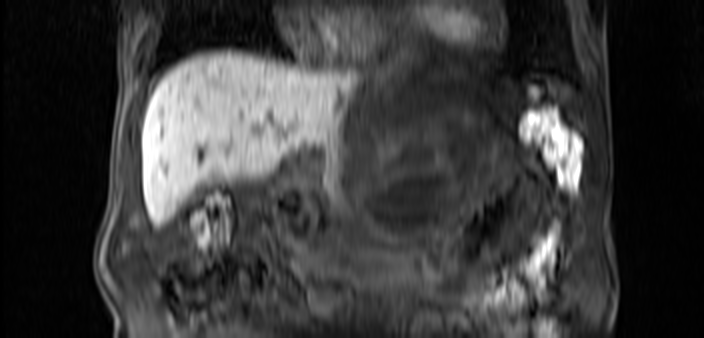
Hepatobiliary-phase MRI of the liver with Gd-EOB-DTPA, coronal reformat.
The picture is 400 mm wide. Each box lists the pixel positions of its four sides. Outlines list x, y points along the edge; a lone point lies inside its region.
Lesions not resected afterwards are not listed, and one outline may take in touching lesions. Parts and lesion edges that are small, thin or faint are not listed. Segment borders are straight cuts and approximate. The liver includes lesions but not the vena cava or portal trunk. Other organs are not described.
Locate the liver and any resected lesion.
The liver lies at outline (193, 53) (240, 53) (288, 63) (297, 74) (458, 74) (483, 91) (483, 109) (501, 117) (485, 125) (509, 138) (511, 167) (496, 184) (479, 184) (453, 200) (428, 231) (377, 237) (366, 221) (353, 221) (326, 199) (320, 149) (287, 147) (262, 179) (195, 189) (179, 215) (155, 231) (142, 194) (144, 112) (168, 64). The hepatic lesion lies at outline (359, 74) (458, 74) (483, 91) (483, 109) (501, 117) (485, 125) (509, 138) (511, 151) (503, 154) (509, 167) (451, 200) (428, 231) (377, 237) (367, 216) (340, 209) (334, 194) (340, 175) (328, 157), in segments II and III, 105 mm across on this slice, darker than the surrounding parenchyma.